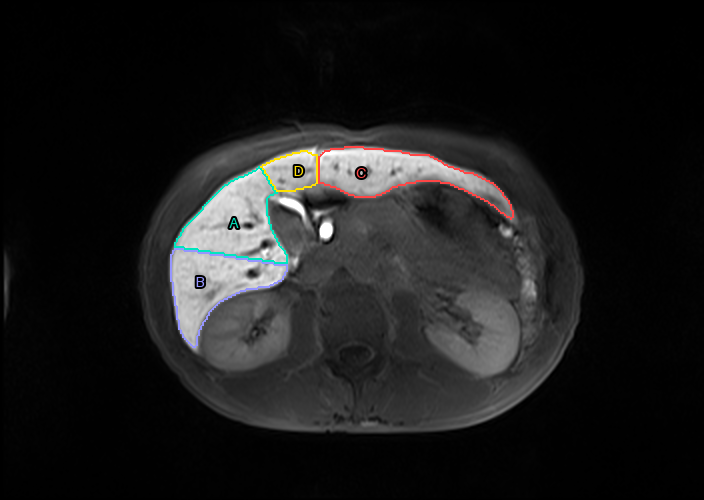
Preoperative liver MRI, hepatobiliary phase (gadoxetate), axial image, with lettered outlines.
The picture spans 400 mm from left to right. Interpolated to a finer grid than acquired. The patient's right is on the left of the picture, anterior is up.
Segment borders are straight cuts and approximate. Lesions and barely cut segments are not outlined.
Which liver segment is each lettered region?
A: Couinaud segment V
B: Couinaud segment VI
C: Couinaud segment III
D: Couinaud segment IV